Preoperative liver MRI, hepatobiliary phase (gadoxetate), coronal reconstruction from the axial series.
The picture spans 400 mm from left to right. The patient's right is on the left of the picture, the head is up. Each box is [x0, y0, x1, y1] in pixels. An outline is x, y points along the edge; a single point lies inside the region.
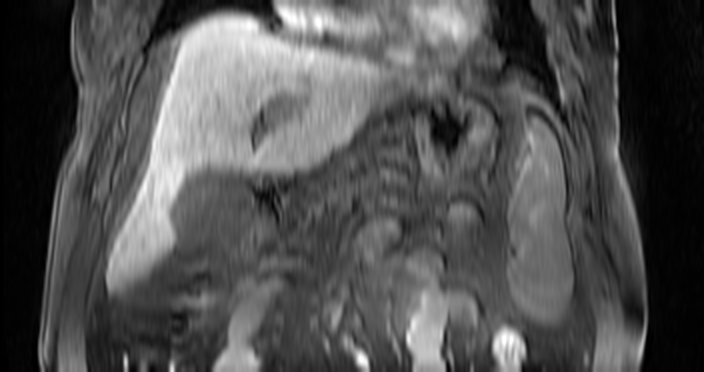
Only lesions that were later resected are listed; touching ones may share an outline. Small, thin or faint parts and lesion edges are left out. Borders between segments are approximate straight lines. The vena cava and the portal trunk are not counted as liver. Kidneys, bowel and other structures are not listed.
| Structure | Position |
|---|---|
| liver | outline 225,6 258,17 279,41 352,52 411,76 446,76 449,85 399,92 390,104 377,104 351,143 320,168 187,173 167,216 173,248 109,295 106,268 150,167 162,88 178,47 197,17 |
| spleen | outline 531,122 545,123 559,152 561,231 567,233 569,265 575,268 565,303 569,312 562,319 521,313 506,271 522,248 510,210 528,155 |
No resected lesion lies on this slice.